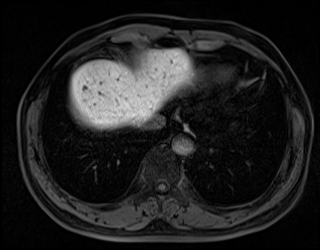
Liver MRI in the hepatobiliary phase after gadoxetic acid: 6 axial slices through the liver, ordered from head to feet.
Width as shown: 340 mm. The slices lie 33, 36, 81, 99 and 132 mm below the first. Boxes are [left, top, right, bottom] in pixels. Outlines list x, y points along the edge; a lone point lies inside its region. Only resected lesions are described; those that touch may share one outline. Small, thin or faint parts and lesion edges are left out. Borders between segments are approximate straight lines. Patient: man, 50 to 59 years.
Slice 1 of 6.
Cuts segments II, IV and VIII.
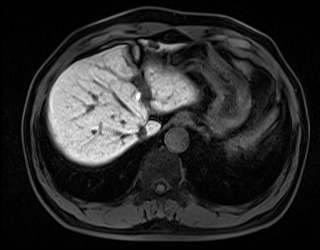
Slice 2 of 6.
Cuts segments I, III, IV, VII and VIII. Focal liver lesion at [147, 41, 159, 49], in segment III, measuring 15 mm on this slice.
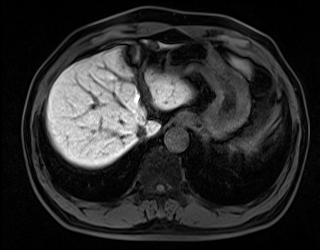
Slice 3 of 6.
Cuts segments I, III, IV, VII and VIII. Focal liver lesion at [148, 40, 158, 48], lying in segment III, longest diameter 13 mm here, hypointense relative to the liver.
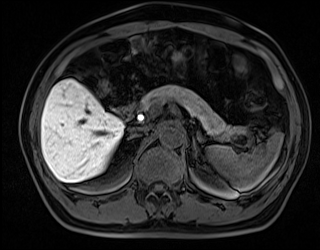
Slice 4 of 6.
Cuts segments V and VI.
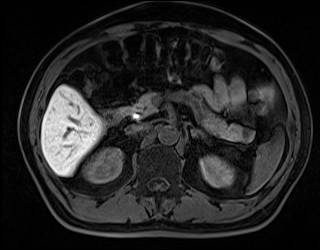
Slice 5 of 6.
Cuts segments V and VI.
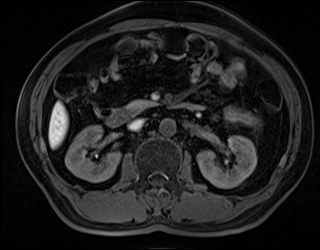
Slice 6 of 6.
Cuts the liver.
Summary: focal liver lesion in segments II and III, up to 17 mm across; later resected. Histology of the resected specimen: hepatocellular carcinoma. Non-tumoral liver on pathology: fibrosis or cirrhosis.